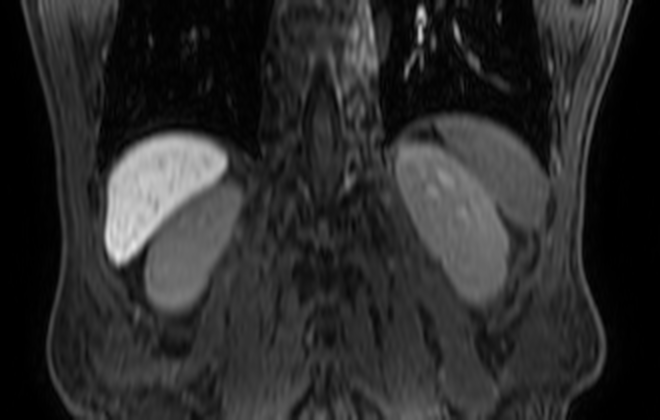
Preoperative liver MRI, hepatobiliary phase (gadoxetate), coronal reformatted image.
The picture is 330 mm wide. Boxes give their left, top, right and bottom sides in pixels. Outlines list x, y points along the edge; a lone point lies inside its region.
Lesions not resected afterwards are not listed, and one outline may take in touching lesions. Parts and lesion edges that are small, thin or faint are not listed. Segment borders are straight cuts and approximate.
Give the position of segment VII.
Outline (177, 132) (181, 136) (200, 136) (223, 153) (225, 166) (216, 179) (112, 179) (114, 169) (137, 144).
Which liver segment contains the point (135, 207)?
Segment VI.
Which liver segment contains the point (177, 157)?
Segment VII.
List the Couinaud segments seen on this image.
Segments VI and VII.